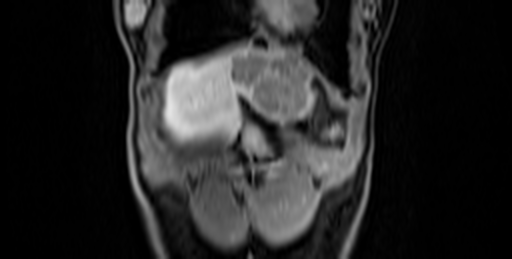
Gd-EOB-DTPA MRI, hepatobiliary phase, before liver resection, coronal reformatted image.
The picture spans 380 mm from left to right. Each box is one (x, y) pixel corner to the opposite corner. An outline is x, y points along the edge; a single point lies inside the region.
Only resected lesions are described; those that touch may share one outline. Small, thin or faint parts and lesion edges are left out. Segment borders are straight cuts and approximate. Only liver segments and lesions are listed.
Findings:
- Segment II: outline 246,45 253,49 301,45 289,51 293,57 303,57 311,69 313,75 309,87 315,94 315,104 251,105 250,98 240,92 240,49
- Segment III: outline 249,125 253,130 257,130 257,132 261,134 265,142 264,153 257,153 255,149 249,149 248,146 244,144 244,134 and outline 253,105 315,105 315,108 309,108 301,120 270,120 264,112 254,112
- Segment IV: outline 228,49 239,49 241,79 237,94 237,128 228,137 225,133 181,137 168,116 166,99 166,89 174,83 178,65 204,61 206,57 216,57
- Lesion: outline 236,53 289,53 291,57 305,61 305,67 313,74 309,82 315,94 313,108 309,108 301,120 270,120 264,112 254,108 248,94 234,83 230,74 232,57; located in segment II with extension into segment III; 71 mm across on this slice; hypointense relative to the liver